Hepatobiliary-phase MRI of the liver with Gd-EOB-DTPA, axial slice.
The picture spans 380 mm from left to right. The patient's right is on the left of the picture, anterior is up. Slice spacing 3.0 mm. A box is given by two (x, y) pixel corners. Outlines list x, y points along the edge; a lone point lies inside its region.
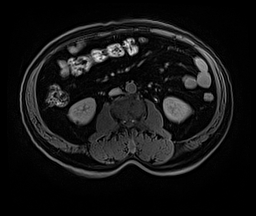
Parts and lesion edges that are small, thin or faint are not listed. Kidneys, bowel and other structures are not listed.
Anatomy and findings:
- Right paraspinal muscle group: (90, 136)-(126, 162)
- Left paraspinal muscle group: (135, 132)-(173, 164)